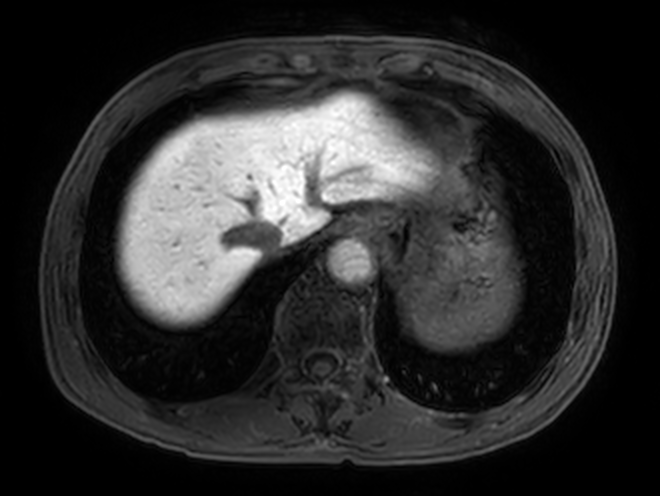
Liver MRI in the hepatobiliary phase after gadoxetic acid, axial image.
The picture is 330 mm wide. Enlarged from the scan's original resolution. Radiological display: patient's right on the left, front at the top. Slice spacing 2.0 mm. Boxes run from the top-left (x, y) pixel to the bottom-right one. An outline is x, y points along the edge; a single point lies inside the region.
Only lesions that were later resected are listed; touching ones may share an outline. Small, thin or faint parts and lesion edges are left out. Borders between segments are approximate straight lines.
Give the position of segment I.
Outline 288,204 315,204 325,208 329,217 313,233 293,243 284,243 280,230 266,216.
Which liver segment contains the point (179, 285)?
Segment VII.
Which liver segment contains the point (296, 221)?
Segment I.
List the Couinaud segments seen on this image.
Segments I, II, IV, VII and VIII.
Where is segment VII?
Outline 222,240 234,248 251,248 257,252 257,259 209,315 187,323 168,323 146,311 132,295 122,269 122,256.